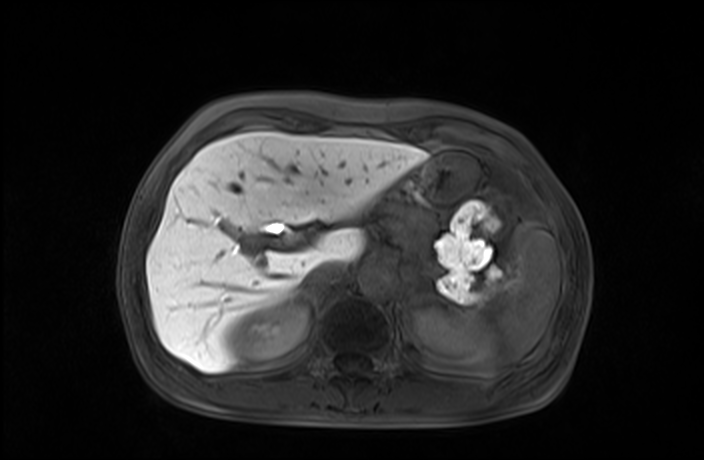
Gd-EOB-DTPA MRI, hepatobiliary phase, before liver resection, transverse slice.
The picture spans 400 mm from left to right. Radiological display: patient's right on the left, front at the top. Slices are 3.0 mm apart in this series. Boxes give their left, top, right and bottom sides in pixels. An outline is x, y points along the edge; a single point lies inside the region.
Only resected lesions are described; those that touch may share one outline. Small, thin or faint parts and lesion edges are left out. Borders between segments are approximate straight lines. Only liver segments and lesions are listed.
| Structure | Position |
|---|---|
| segment 1 | outline (342, 228) (355, 228) (365, 234) (363, 255) (347, 265) (328, 263) (304, 273) (296, 252) (315, 246) (322, 234) |
| segment 3 | outline (296, 138) (385, 140) (421, 148) (427, 152) (427, 159) (404, 171) (393, 185) (345, 223) (320, 225) (312, 215) |
| segment 4 | outline (242, 134) (285, 134) (295, 138) (313, 216) (311, 225) (304, 223) (290, 227) (208, 151) (208, 146) |
| segment 5 | outline (202, 150) (217, 158) (285, 222) (266, 225) (261, 232) (261, 243) (272, 252) (295, 254) (303, 272) (301, 277) (146, 275) (148, 250) (160, 229) (170, 188) (186, 164) |
| segment 6 | outline (148, 278) (301, 279) (287, 297) (252, 309) (239, 320) (231, 338) (231, 355) (237, 363) (229, 371) (206, 373) (184, 363) (162, 345) (154, 329) |
No resected lesion lies on this slice.